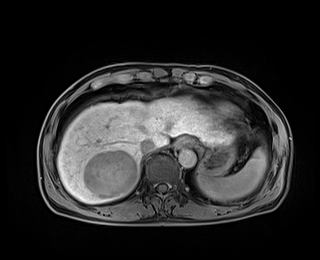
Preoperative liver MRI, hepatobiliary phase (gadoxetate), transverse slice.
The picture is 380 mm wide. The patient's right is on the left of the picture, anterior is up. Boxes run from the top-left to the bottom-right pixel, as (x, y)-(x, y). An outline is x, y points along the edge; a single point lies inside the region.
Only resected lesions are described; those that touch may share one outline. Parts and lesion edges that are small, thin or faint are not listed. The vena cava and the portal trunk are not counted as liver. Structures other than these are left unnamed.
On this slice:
- Liver: outline (175, 97) (189, 97) (203, 104) (229, 131) (234, 132) (234, 139) (226, 145) (209, 145) (192, 134) (182, 134) (169, 136) (165, 145) (156, 147) (149, 136) (138, 143) (139, 178) (125, 196) (108, 203) (92, 204) (79, 200) (65, 188) (56, 166) (57, 155) (67, 126) (82, 111) (104, 102) (138, 101) (147, 105) (158, 99)
- Spleen: outline (259, 148) (263, 150) (266, 158) (266, 166) (261, 178) (243, 194) (234, 197) (213, 196) (207, 193) (200, 186) (200, 183) (198, 182) (198, 176) (200, 174) (211, 178) (234, 176) (235, 174) (243, 170)
- Liver lesion: outline (110, 150) (125, 151) (136, 162) (137, 178) (133, 185) (124, 193) (120, 193) (116, 197) (101, 199) (90, 192) (86, 187) (84, 180) (84, 168) (96, 154); measuring 67 mm on this slice; darker than the surrounding parenchyma